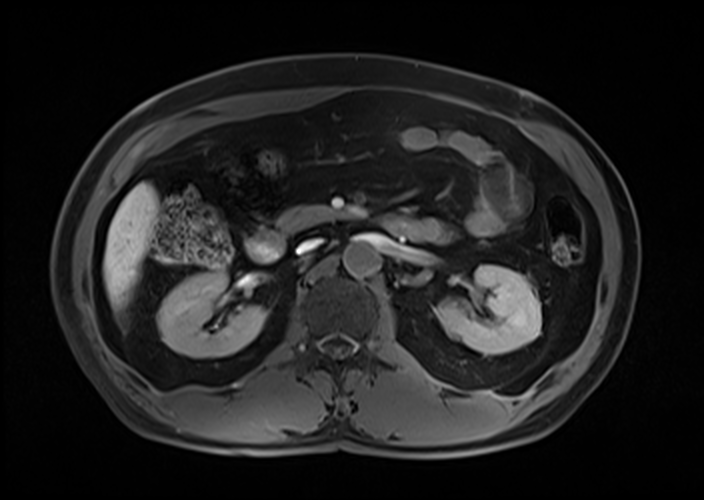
Gadoxetic acid (Gd-EOB-DTPA) enhanced liver MRI, hepatobiliary phase, axial slice.
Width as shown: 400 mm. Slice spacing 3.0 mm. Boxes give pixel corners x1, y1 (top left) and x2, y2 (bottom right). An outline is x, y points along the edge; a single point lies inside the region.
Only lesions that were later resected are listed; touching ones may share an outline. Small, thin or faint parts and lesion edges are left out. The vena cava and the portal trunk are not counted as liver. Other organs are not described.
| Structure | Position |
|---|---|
| liver | x1=104 y1=184 x2=157 y2=311 |
| right paraspinal muscle group | x1=170 y1=370 x2=331 y2=439 |
| left paraspinal muscle group | x1=346 y1=370 x2=505 y2=441 |
No resected lesion lies on this slice.